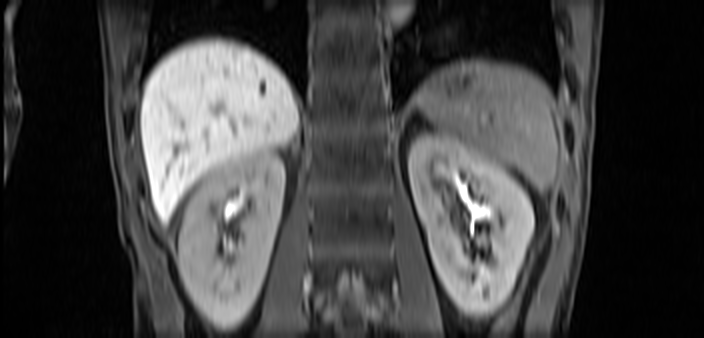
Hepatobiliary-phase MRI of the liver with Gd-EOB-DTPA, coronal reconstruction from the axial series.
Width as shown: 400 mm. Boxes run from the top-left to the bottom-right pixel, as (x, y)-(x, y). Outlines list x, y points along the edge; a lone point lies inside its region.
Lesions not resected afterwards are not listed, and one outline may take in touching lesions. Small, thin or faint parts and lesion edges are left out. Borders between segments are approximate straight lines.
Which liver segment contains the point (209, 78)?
Couinaud segment VII.
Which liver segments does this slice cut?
Couinaud segments VI and VII.
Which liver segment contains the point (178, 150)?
Couinaud segment VI.